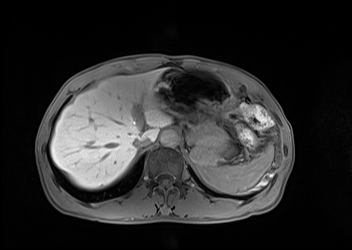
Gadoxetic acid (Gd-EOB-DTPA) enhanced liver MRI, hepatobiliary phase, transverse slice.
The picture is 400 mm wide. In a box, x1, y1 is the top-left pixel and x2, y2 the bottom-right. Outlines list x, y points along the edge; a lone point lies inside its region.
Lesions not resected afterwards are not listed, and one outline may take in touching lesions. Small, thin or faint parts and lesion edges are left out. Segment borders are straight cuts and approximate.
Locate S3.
Outline 166,67 169,68 161,72 154,82 153,96 158,109 169,119 169,122 161,127 151,127 147,123 145,118 144,109 139,93 137,75.
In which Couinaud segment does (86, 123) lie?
S8.
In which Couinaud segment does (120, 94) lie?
S4.
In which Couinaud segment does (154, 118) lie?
S3.
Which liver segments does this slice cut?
S1, S3, S4, S7 and S8.